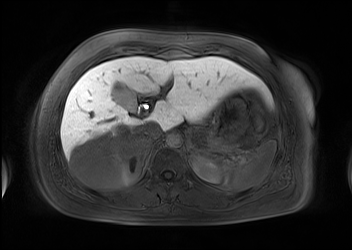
Preoperative liver MRI, hepatobiliary phase (gadoxetate), axial slice.
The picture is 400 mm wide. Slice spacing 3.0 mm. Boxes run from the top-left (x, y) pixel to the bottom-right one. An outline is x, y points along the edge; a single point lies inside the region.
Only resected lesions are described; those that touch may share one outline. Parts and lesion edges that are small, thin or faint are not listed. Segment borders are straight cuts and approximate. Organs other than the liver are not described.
Segment I is seen at (164, 113). Segment III: (199, 84). Segment IV lies at (144, 74). Segment V lies at (91, 94). Segment VI lies at (106, 154). The hepatic lesion is seen at (69, 126) to (145, 190), lying in segment VI, longest diameter 92 mm here, hypointense relative to the liver.